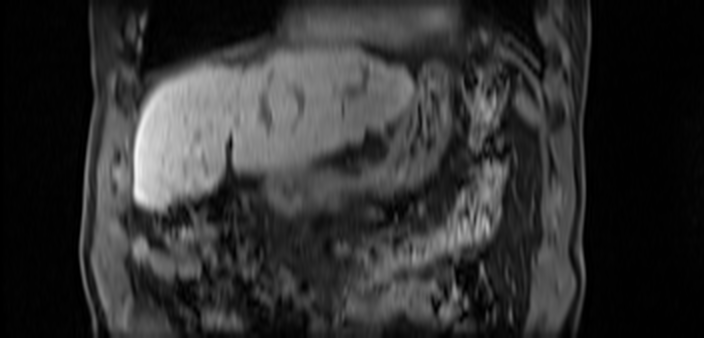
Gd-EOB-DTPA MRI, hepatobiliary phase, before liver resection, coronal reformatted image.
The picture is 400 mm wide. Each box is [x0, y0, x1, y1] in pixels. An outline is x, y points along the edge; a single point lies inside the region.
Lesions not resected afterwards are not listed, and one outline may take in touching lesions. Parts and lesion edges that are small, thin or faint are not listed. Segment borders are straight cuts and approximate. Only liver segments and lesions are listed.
Located structures:
- S2: (318, 81)
- S3: (284, 140)
- S4: (194, 115)
- S5: (149, 159)